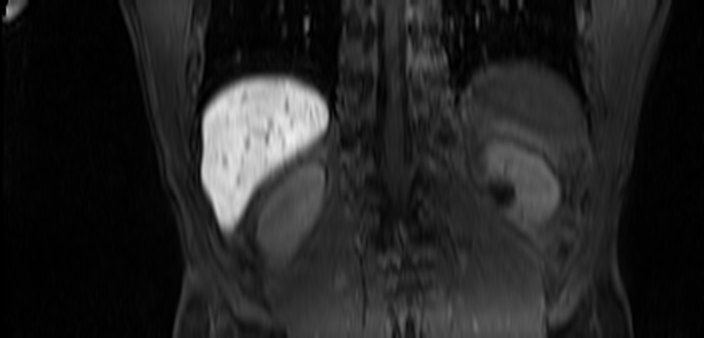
Hepatobiliary-phase MRI of the liver with Gd-EOB-DTPA, coronal reconstruction from the axial series.
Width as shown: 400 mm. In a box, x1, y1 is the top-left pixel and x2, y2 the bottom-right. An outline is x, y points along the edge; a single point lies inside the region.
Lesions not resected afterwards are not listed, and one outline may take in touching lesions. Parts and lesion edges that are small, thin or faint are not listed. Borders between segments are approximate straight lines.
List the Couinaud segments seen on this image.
Segments 6 and 7.
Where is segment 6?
Outline 204,127 323,127 323,130 314,142 308,142 306,147 301,147 293,157 287,157 278,168 260,179 247,196 237,220 225,226 202,178.
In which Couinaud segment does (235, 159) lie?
Segment 6.